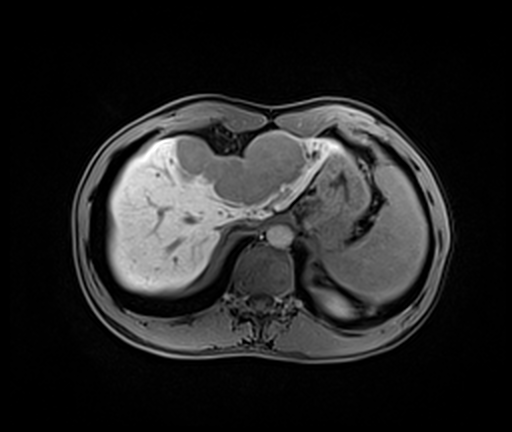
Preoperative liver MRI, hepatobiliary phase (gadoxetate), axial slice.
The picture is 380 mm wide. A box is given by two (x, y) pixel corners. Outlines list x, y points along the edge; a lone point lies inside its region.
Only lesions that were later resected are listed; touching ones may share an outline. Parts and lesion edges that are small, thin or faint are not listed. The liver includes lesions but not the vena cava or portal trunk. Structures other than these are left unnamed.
The liver is seen at outline (270, 130) (283, 130) (300, 140) (331, 140) (337, 149) (323, 158) (307, 185) (285, 207) (266, 203) (261, 207) (269, 215) (263, 219) (246, 213) (222, 223) (205, 267) (185, 285) (169, 291) (126, 287) (110, 261) (114, 227) (110, 198) (128, 162) (154, 144) (176, 136) (197, 136) (216, 156) (241, 158) (256, 136). The spleen lies at outline (380, 162) (391, 162) (403, 174) (425, 218) (425, 253) (419, 267) (411, 281) (387, 299) (356, 295) (324, 269) (328, 254) (359, 244) (372, 231) (378, 212) (388, 203) (374, 183) (374, 168). Hepatic lesion: outline (270, 130) (283, 130) (297, 138) (305, 152) (305, 165) (295, 181) (280, 183) (259, 203) (226, 199) (216, 193) (203, 173) (188, 173) (178, 163) (176, 142) (180, 140) (199, 140) (216, 156) (243, 158) (248, 144), 98 mm across on this slice, hypointense to the surrounding liver.